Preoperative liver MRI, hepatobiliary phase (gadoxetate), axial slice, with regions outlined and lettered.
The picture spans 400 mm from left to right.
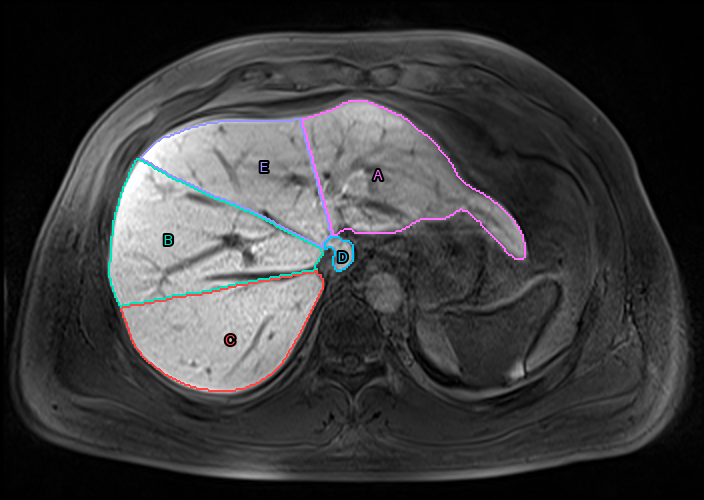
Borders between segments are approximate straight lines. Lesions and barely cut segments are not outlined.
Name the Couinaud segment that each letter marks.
A: Couinaud segment II
B: Couinaud segment VIII
C: Couinaud segment VII
D: Couinaud segment I
E: Couinaud segment IV